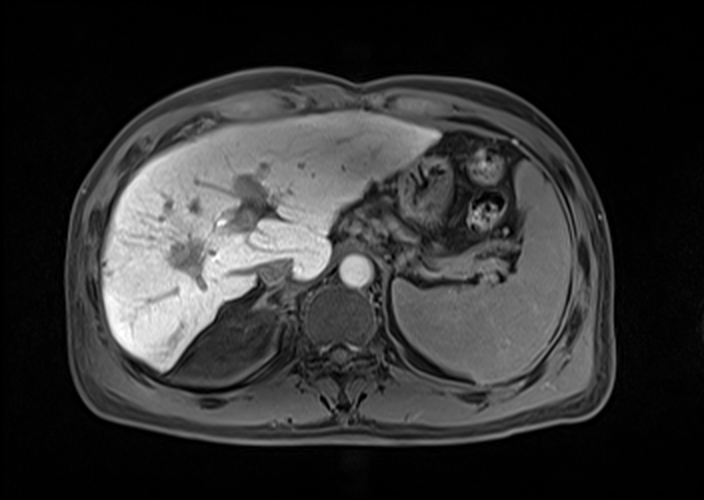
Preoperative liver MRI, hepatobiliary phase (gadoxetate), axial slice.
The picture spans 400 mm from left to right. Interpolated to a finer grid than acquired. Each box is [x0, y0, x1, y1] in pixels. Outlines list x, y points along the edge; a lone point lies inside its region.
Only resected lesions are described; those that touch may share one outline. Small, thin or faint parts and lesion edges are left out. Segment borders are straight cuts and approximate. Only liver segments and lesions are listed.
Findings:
- Segment I (caudate lobe): (310, 250)
- Segment II (left lateral section, superior): (314, 164)
- Segment IV (left medial section): (209, 168)
- Segment VII (right posterior section, superior): (153, 318)
- Segment VIII (right anterior section, superior): (157, 229)